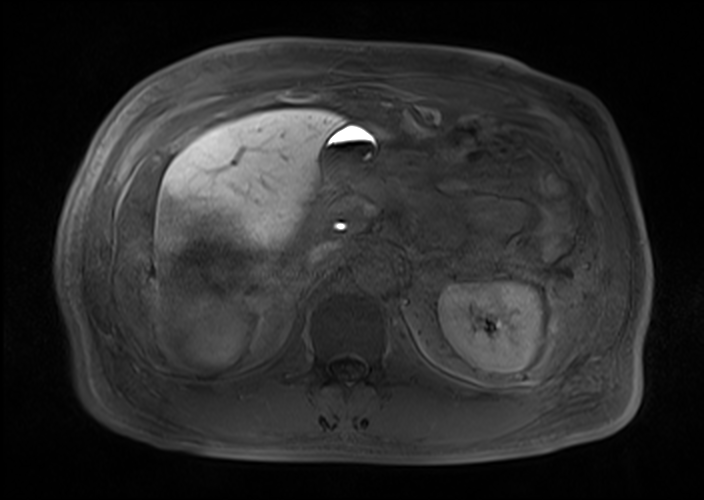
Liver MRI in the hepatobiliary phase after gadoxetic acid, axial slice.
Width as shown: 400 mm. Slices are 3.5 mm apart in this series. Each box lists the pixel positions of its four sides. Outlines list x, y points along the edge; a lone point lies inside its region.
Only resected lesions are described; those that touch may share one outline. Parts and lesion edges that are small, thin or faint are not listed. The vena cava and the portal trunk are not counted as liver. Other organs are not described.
Liver: left=152, top=108, right=349, bottom=331. The right back muscle group (paraspinal) is seen at left=154, top=380, right=345, bottom=439. The left back muscle group (paraspinal) is seen at left=350, top=386, right=535, bottom=445. The focal liver lesion lies at left=156, top=196, right=269, bottom=307, longest diameter 84 mm here, hypointense relative to the liver.